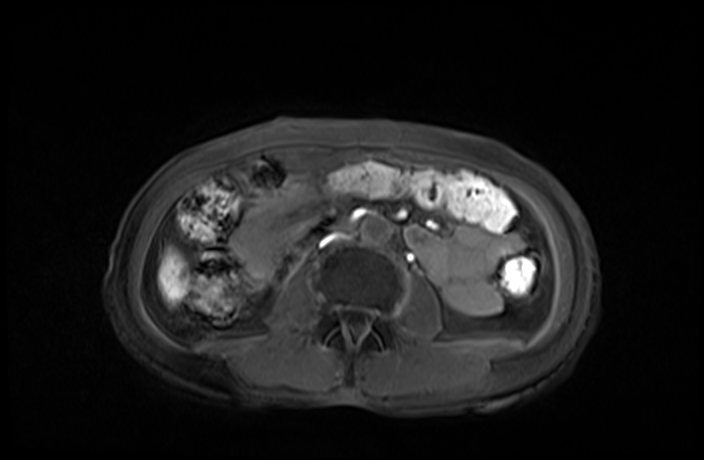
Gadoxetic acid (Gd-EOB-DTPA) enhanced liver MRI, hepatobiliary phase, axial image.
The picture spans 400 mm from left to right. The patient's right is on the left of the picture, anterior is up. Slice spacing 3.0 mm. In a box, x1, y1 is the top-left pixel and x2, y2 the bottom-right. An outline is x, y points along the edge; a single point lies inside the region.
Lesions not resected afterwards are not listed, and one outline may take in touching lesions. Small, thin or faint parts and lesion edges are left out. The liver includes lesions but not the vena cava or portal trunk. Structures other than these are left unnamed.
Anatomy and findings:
- Liver: x1=160 y1=248 x2=187 y2=305
- Right paraspinal muscle group (erector spinae): x1=230 y1=332 x2=341 y2=391
- Left paraspinal muscle group (erector spinae): x1=362 y1=332 x2=487 y2=395
No resected lesion lies on this slice.